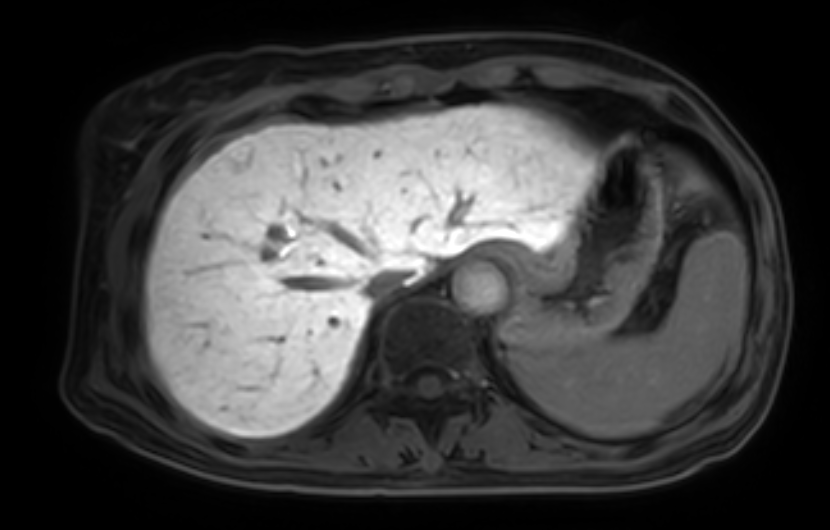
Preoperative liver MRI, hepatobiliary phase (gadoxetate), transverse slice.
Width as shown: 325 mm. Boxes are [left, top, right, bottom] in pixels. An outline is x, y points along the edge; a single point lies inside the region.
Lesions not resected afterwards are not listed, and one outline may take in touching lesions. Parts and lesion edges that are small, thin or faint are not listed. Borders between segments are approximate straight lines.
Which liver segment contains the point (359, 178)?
Segment IV.
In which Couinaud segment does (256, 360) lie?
Segment VII.
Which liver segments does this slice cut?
Segments I, II, IV, VII and VIII.